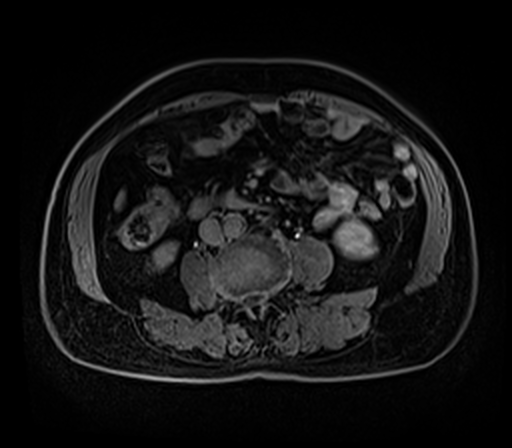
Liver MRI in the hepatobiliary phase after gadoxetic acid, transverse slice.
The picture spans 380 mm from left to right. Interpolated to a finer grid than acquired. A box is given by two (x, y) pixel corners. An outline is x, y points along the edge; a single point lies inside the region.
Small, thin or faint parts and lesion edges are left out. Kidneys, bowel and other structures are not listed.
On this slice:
- Right paraspinal muscle group: (144, 316)-(249, 357)
- Left paraspinal muscle group: (274, 308)-(369, 355)